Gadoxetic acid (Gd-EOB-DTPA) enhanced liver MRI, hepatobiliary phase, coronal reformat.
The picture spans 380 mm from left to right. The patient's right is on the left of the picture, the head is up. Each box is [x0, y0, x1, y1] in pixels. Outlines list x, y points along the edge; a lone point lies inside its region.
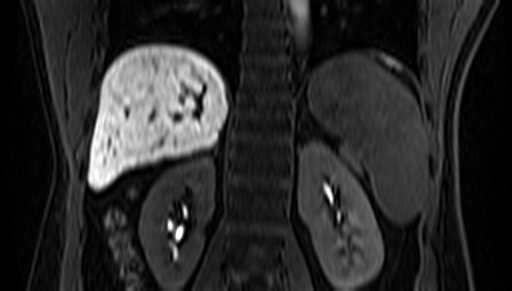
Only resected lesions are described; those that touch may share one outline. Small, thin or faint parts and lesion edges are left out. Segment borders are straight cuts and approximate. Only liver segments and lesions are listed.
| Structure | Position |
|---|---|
| segment VI | (126, 135) |
| segment VII | (157, 74) |
This slice passes through no resected lesion.